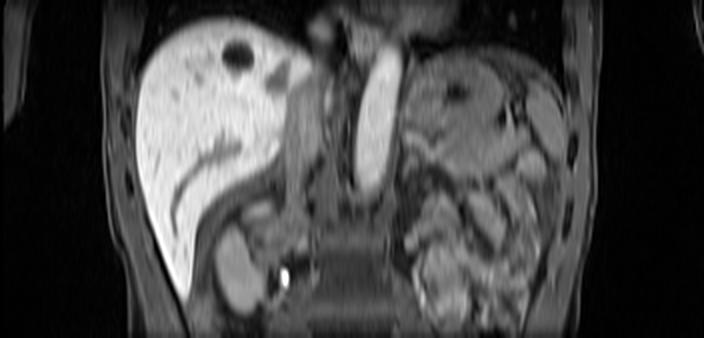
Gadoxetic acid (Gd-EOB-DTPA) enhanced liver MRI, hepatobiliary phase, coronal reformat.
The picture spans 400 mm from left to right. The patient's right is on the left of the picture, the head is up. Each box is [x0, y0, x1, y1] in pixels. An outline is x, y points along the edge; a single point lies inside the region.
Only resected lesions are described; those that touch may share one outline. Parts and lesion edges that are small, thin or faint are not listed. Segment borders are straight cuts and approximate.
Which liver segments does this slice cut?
Segments V, VI, VII and VIII.
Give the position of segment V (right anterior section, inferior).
[136, 116, 289, 184].
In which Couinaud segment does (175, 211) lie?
Segment VI (right posterior section, inferior).
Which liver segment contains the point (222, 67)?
Segment VIII (right anterior section, superior).
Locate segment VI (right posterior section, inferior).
Outline 142,185 233,185 225,194 219,194 203,212 195,233 191,289 186,300 180,299 162,257.